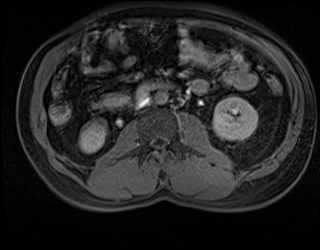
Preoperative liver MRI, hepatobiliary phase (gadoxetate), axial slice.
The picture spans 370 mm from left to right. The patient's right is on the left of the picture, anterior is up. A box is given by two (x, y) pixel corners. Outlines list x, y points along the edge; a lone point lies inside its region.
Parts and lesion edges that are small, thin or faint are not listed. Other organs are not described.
Right paraspinal musculature: (89, 158)-(158, 198). The left paraspinal musculature is seen at (165, 157)-(235, 199).